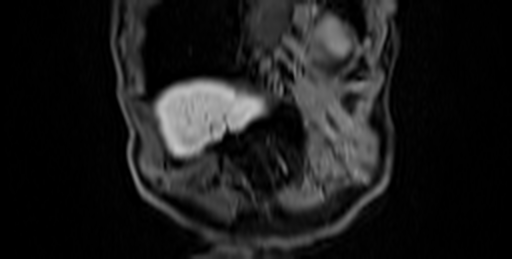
Gadoxetic acid (Gd-EOB-DTPA) enhanced liver MRI, hepatobiliary phase, coronal reformatted image.
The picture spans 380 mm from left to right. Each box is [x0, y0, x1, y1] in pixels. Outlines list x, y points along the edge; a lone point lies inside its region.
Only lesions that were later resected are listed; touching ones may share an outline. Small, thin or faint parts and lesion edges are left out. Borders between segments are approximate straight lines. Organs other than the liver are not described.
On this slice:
- Segment III: [228, 101, 263, 128]
- Segment IV: [172, 81, 233, 153]
- Segment V: outline 161,101 177,101 175,120 171,126 173,130 172,145 170,144 162,128 162,122 158,112 158,106